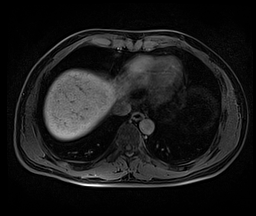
Hepatobiliary-phase MRI of the liver with Gd-EOB-DTPA: 6 axial slices through the liver, ordered from head to feet.
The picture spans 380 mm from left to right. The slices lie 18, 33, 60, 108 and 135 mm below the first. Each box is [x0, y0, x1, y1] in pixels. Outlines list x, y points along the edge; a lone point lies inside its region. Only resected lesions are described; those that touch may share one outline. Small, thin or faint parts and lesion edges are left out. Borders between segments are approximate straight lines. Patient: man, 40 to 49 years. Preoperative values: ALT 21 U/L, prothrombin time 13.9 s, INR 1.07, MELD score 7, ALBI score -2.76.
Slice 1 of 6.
Shows segments II, IV, VII and VIII.
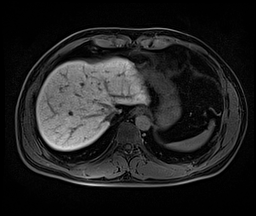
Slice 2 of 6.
Shows segments II, IV, VII and VIII.
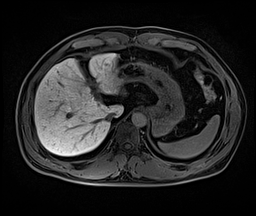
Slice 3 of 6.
Shows segments I, III, IV, VII and VIII.
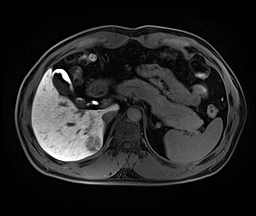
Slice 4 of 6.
Shows segments I, V and VI. Lesion at [85, 136, 100, 152], lying in segment VI, measuring 27 mm on this slice, hypointense relative to the liver.
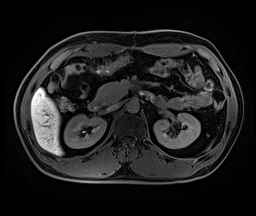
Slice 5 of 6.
Shows segments V and VI.
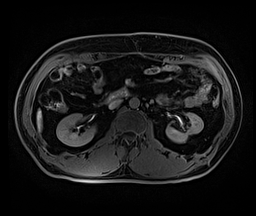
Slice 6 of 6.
Shows the liver.
Impression: lesion in segment VI, up to 28 mm across; later resected. Pathology result on record: hepatocellular carcinoma. Non-tumoral liver on pathology: fibrosis or cirrhosis.
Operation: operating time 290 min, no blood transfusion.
Outcome: no grade B/C post-hepatectomy liver failure.